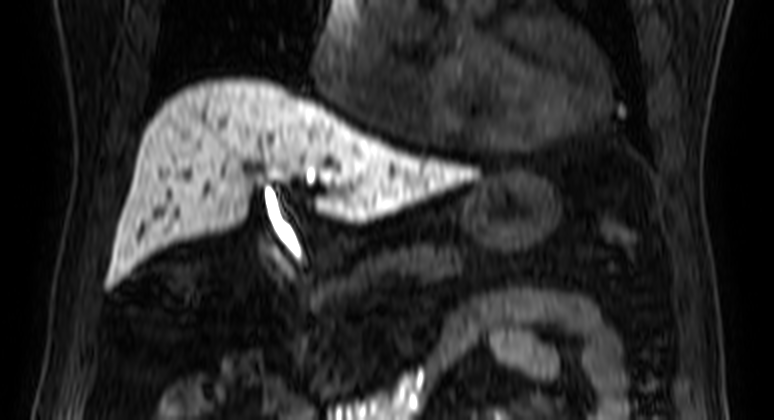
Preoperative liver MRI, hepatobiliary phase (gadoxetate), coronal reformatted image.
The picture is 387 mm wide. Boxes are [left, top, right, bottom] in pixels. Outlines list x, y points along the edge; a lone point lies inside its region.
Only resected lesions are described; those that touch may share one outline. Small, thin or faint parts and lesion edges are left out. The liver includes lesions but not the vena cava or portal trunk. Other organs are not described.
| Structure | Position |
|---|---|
| liver | outline 221,76 270,76 353,128 435,160 468,164 475,174 451,183 448,191 429,191 366,219 325,219 316,205 332,185 291,179 302,173 285,171 253,185 240,223 151,247 130,275 109,287 106,277 152,117 177,92 |